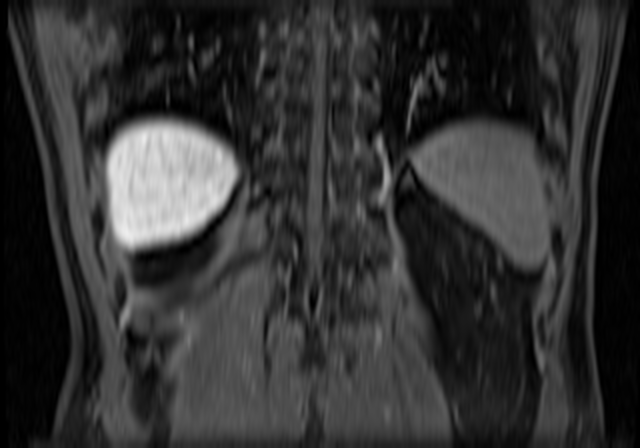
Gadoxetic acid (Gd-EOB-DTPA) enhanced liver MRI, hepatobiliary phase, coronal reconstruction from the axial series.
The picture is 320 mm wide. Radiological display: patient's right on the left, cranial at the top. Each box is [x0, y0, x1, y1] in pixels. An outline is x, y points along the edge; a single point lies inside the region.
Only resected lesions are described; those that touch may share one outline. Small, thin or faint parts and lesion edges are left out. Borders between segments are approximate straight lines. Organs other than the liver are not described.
Segment VI (right posterior section, inferior) lies at (144, 219). Segment VII (right posterior section, superior) lies at (152, 157).